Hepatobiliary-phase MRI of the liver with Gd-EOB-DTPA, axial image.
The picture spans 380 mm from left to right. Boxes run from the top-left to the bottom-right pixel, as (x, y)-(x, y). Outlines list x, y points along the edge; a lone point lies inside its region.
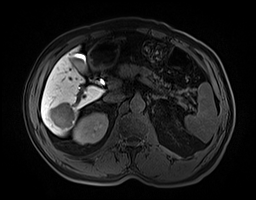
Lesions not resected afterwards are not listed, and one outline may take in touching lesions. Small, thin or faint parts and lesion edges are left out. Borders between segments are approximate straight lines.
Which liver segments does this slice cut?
S5 and S6.
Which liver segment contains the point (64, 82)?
S5.
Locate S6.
Outline (52, 98) (72, 98) (76, 99) (77, 101) (79, 101) (83, 98) (95, 98) (77, 109) (77, 117) (75, 120) (75, 123) (69, 130) (60, 135) (54, 133) (45, 124) (41, 114) (42, 100).
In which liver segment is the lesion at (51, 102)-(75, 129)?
S6.
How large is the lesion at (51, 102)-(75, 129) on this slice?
About 42 mm.
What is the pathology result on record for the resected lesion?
Hepatocellular carcinoma.